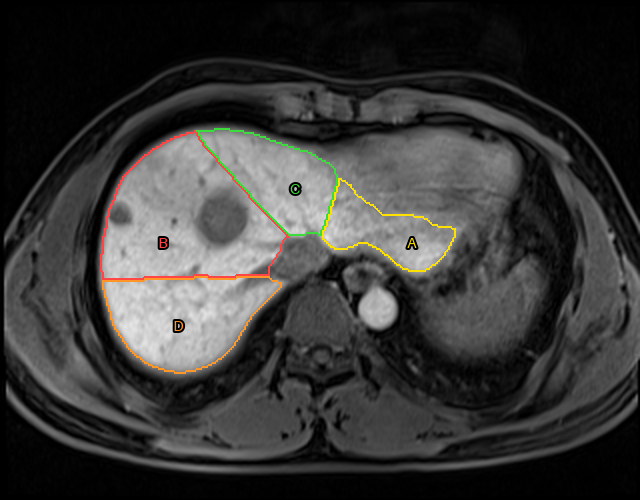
Gadoxetic acid (Gd-EOB-DTPA) enhanced liver MRI, hepatobiliary phase, axial slice, with regions outlined and lettered.
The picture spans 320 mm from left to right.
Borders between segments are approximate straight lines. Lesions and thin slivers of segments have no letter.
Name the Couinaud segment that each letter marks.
A: segment II (left lateral section, superior)
B: segment VIII (right anterior section, superior)
C: segment IV (left medial section)
D: segment VII (right posterior section, superior)